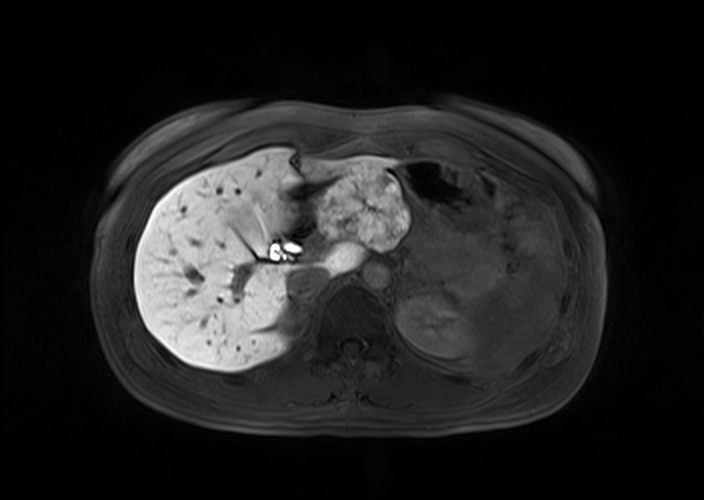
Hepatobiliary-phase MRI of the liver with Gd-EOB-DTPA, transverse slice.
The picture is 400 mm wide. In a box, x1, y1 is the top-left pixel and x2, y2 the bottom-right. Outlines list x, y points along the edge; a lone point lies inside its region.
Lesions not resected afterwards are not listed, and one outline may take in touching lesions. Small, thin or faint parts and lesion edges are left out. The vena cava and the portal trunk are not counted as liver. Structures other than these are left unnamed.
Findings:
- Liver: x1=134 y1=148 x2=301 y2=371 and x1=300 y1=156 x2=411 y2=273
- Spleen: x1=488 y1=264 x2=553 y2=365
- Hepatic lesion: x1=316 y1=170 x2=411 y2=253; measuring 55 mm on this slice